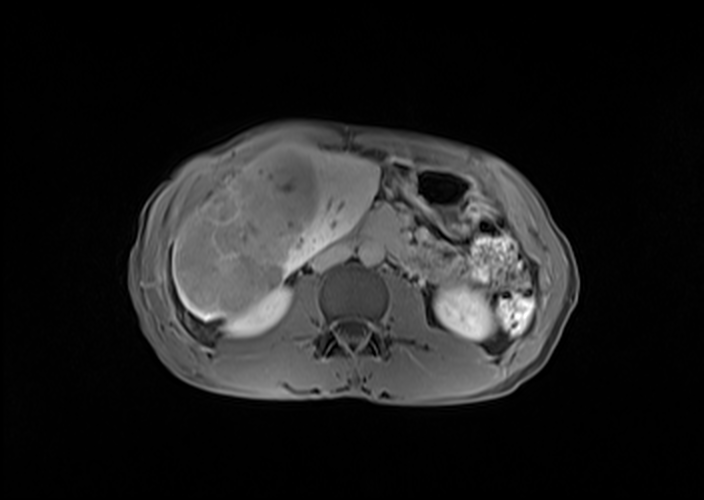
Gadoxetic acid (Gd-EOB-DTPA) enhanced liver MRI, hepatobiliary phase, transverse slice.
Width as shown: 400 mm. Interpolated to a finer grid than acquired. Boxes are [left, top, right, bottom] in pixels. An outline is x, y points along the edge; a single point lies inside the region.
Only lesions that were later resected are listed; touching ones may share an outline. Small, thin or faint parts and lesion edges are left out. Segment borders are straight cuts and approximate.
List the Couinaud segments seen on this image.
Segments IV, V and VI.
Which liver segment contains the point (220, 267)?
Segment VI.
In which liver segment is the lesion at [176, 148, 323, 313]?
Segments IV, V and VI.
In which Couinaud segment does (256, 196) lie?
Segment V.